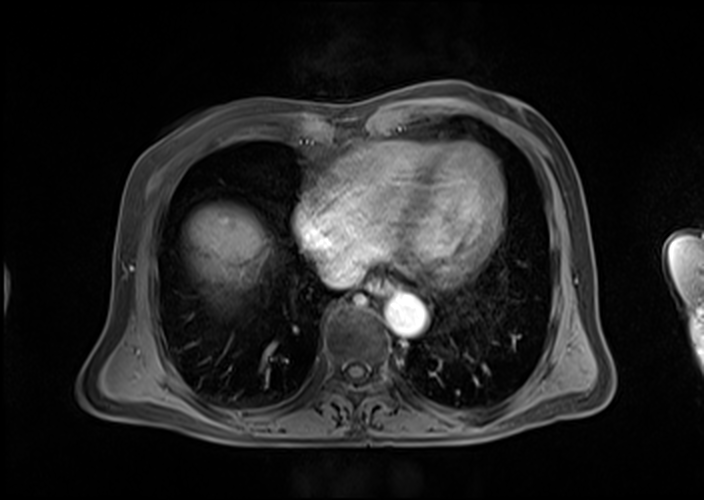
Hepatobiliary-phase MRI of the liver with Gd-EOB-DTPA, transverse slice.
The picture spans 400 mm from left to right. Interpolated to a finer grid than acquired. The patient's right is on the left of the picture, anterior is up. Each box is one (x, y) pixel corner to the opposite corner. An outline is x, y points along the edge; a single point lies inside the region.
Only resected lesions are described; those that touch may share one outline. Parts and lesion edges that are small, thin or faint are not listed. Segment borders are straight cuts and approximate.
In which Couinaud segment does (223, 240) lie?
S8.
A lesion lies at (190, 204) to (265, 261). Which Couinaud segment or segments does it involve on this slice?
S8.
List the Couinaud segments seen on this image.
S8.
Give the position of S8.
Outline 208,204 241,208 255,216 263,226 263,249 235,275 206,273 190,255 190,220.